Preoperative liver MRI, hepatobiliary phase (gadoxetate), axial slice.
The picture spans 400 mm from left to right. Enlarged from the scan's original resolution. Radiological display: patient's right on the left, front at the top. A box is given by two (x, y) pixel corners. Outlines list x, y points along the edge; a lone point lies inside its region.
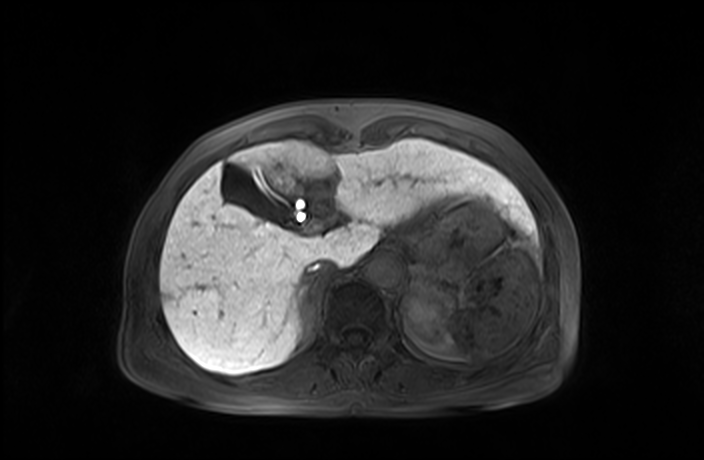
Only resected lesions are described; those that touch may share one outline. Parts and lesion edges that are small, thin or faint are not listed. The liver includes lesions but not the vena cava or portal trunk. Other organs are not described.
The liver occupies outline (404, 138) (461, 150) (503, 174) (537, 235) (487, 199) (438, 195) (378, 225) (377, 243) (349, 267) (303, 266) (297, 341) (285, 361) (245, 373) (196, 363) (160, 297) (160, 260) (186, 192) (221, 164) (224, 204) (298, 236) (325, 236) (350, 221) (336, 201) (337, 169) (300, 181) (232, 158) (286, 140) (339, 156). The spleen occupies (454, 254)-(533, 357). The liver lesion is seen at (162, 290)-(173, 299), 7 mm across on this slice, darker than the surrounding parenchyma.